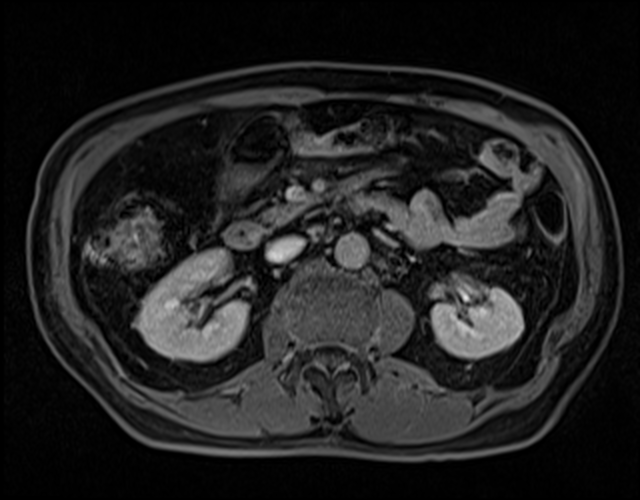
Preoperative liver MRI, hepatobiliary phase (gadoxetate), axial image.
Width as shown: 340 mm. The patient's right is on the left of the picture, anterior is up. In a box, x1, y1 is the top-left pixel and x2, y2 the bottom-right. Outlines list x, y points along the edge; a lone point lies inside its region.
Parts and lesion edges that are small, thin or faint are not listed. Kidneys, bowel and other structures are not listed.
The right paraspinal musculature lies at x1=178 y1=378 x2=325 y2=435. The left paraspinal musculature lies at x1=338 y1=376 x2=473 y2=441.